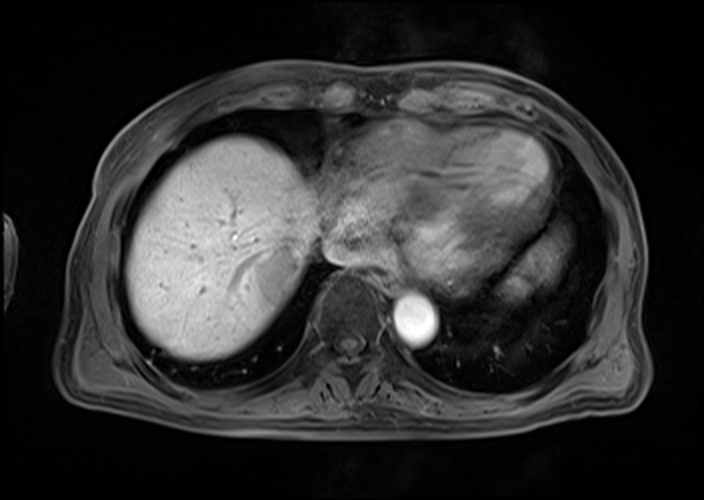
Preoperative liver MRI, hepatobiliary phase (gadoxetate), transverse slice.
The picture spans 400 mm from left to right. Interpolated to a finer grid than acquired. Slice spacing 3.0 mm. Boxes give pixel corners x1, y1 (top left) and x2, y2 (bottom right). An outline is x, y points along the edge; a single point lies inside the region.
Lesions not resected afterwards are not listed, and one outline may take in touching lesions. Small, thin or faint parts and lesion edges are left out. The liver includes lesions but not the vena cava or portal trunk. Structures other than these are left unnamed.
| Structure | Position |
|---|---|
| liver | outline 228,136 259,140 293,168 317,214 319,235 307,246 309,251 305,254 303,273 265,327 243,349 200,361 164,351 144,335 130,311 126,266 130,261 130,240 138,214 158,182 194,150 |
| hepatic lesion | outline 282,246 287,246 293,250 295,267 291,275 281,284 283,288 281,297 275,301 270,301 262,295 258,287 256,270 260,264 271,258 276,253 276,250; measuring 33 mm on this slice |